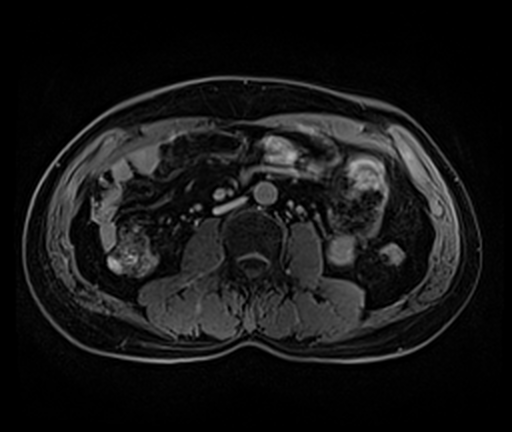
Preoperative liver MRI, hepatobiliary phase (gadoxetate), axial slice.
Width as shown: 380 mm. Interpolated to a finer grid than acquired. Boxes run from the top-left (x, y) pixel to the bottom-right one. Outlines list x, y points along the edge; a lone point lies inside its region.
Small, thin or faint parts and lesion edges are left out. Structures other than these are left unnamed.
{"right paraspinal muscle group": "(148, 282) to (241, 339)", "left paraspinal muscle group": "(256, 288) to (349, 339)"}